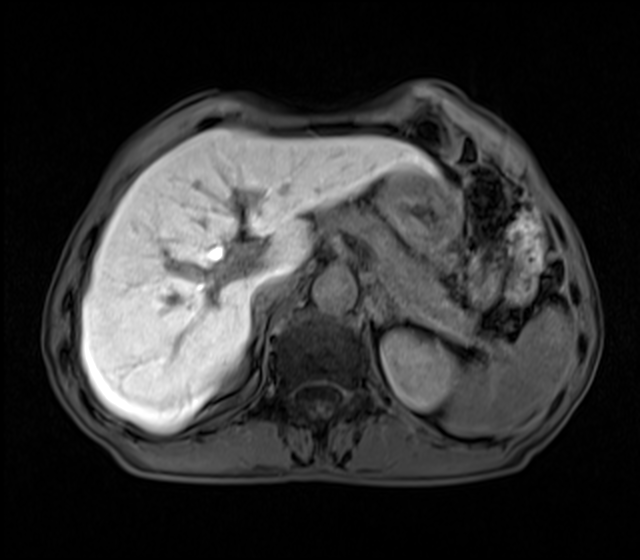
Gadoxetic acid (Gd-EOB-DTPA) enhanced liver MRI, hepatobiliary phase, axial slice.
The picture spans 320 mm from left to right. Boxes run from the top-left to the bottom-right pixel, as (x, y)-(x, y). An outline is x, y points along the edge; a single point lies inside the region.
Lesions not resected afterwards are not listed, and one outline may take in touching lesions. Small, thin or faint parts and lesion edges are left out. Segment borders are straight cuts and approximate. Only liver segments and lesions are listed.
{"S1": "outline (296, 220) (307, 220) (311, 226) (309, 257) (289, 277) (256, 283) (254, 276) (264, 269) (264, 258) (270, 247) (268, 236)", "S3": "outline (244, 134) (262, 138) (329, 138) (342, 134) (399, 138) (423, 148) (437, 164) (439, 175) (434, 177) (421, 169) (396, 171) (339, 203) (306, 211) (267, 237) (258, 237) (246, 223)", "S4": "outline (218, 128) (243, 134) (245, 203) (239, 206) (239, 231) (231, 243) (224, 243) (203, 225) (136, 185) (136, 180) (164, 154) (202, 132)", "S5": "outline (132, 184) (203, 226) (259, 266) (259, 273) (253, 276) (255, 289) (191, 297) (86, 301) (104, 234)", "S6": "outline (228, 292) (251, 292) (249, 335) (239, 357) (183, 429) (158, 435) (116, 415) (96, 397) (80, 355) (84, 300) (119, 302)"}
No lesion that was later resected is cut by this slice.